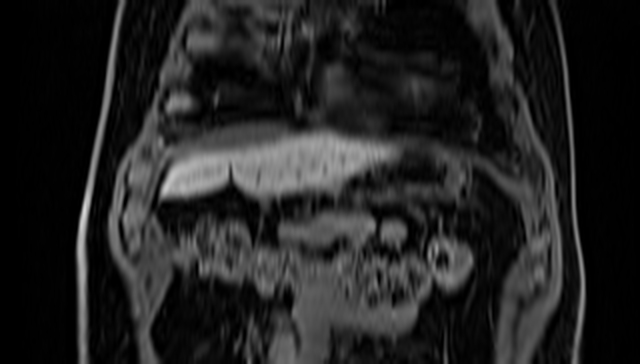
Gd-EOB-DTPA MRI, hepatobiliary phase, before liver resection, coronal reformat.
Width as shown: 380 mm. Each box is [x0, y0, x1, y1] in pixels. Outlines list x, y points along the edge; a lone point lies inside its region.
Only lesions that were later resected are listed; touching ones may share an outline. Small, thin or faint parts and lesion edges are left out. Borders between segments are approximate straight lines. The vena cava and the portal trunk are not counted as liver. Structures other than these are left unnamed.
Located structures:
- Liver: outline 307,131 336,131 339,137 361,137 363,142 389,142 395,155 355,171 338,186 319,186 316,191 251,196 236,185 230,172 214,191 199,191 196,196 162,195 170,168 193,152 220,152 222,147 246,147 248,142 278,142 280,137 304,137
No lesion that was later resected is cut by this slice.